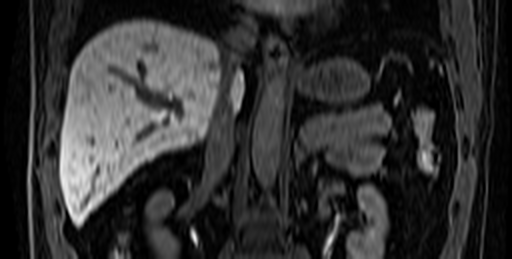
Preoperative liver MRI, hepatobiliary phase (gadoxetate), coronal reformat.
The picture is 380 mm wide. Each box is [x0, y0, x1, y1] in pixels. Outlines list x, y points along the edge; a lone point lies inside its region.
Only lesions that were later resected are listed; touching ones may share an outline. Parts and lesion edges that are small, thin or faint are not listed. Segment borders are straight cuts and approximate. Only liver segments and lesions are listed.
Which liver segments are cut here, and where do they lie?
S1 occupies outline 219,77 219,95 217,98 217,104 209,117 208,110 206,108 206,97 214,82 and outline 236,69 241,69 245,87 237,112 232,112 226,99 226,86 228,78. S5: outline 68,97 140,97 146,105 164,109 174,117 181,117 184,112 182,97 205,97 209,120 203,136 190,145 164,149 137,165 77,226 70,217 60,180 60,146. S8 occupies outline 139,16 142,20 174,24 176,28 194,32 215,45 219,76 207,95 159,96 156,92 139,92 137,96 68,96 72,65 88,41 111,24 137,20.